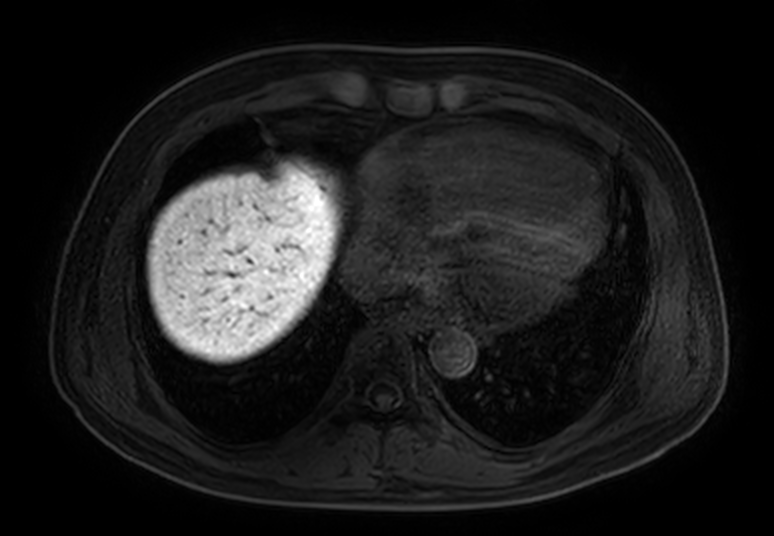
Gd-EOB-DTPA MRI, hepatobiliary phase, before liver resection, axial slice.
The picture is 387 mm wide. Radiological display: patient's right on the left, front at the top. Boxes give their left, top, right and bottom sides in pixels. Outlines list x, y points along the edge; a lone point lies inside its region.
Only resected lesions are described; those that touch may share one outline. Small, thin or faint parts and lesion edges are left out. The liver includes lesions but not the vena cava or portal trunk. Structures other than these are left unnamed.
{"liver": "outline (282, 154) (286, 158) (333, 162) (343, 172) (347, 199) (323, 281) (303, 304) (303, 311) (293, 325) (261, 349) (237, 359) (208, 359) (184, 351) (170, 339) (164, 326) (160, 329) (154, 321) (146, 285) (146, 252) (154, 222) (162, 219) (164, 210) (180, 192) (200, 178) (230, 168) (261, 168)"}
This slice passes through no resected lesion.